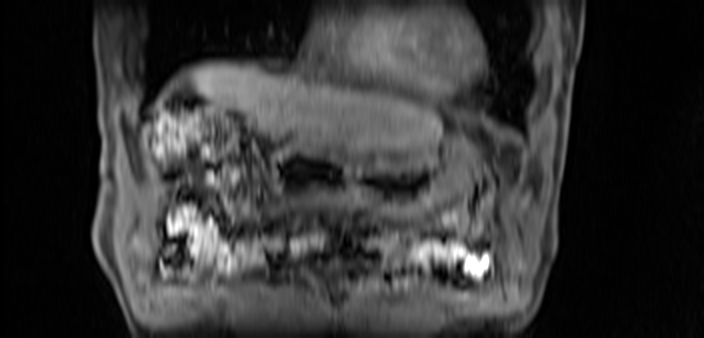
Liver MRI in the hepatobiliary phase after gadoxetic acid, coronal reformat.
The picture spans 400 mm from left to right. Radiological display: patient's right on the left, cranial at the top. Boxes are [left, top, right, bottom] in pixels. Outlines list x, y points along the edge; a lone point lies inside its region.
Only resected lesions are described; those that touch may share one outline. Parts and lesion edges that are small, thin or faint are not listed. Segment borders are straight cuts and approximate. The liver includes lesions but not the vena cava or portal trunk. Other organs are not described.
The liver is seen at outline 197,69 246,69 261,79 298,79 313,90 390,95 393,100 406,100 417,111 436,111 441,135 428,142 422,152 407,152 404,147 297,142 296,131 255,131 258,120 238,110 221,110 194,88 190,75.